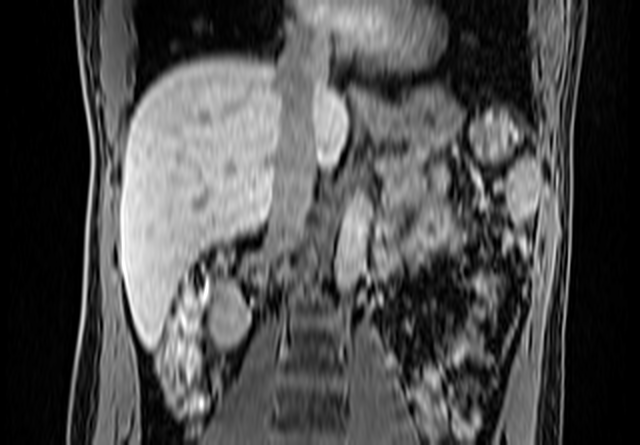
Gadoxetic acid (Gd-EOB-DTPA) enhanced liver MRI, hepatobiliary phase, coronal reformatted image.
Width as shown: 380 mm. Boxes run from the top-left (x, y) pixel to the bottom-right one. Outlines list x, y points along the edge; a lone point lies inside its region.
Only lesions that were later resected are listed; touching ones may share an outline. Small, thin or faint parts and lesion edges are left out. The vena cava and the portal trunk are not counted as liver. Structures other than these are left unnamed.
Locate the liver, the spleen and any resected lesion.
Liver: (120, 56) to (283, 343) and (312, 86) to (351, 171). The spleen is seen at (506, 157) to (537, 216).
This slice passes through no resected lesion.